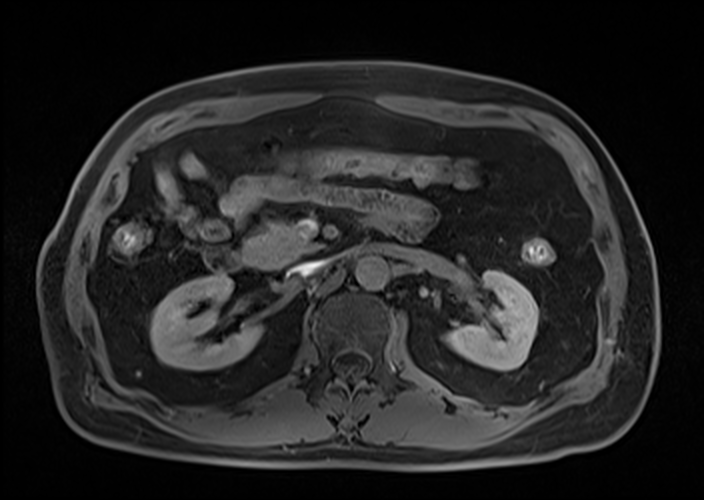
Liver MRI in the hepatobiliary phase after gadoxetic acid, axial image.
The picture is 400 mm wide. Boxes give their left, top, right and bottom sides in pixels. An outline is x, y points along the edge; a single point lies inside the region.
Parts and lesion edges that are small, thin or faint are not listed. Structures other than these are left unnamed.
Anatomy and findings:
- Right paraspinal muscle group: outline (290, 390) (303, 392) (312, 406) (324, 396) (337, 396) (341, 400) (339, 415) (329, 420) (333, 431) (327, 437) (256, 445) (202, 437) (184, 425) (186, 420) (202, 414) (249, 416) (264, 402)
- Left paraspinal muscle group: outline (404, 390) (437, 396) (450, 414) (481, 410) (501, 416) (505, 425) (493, 435) (457, 445) (364, 439) (364, 420) (356, 417) (356, 404) (370, 394) (377, 394) (382, 404) (391, 404)